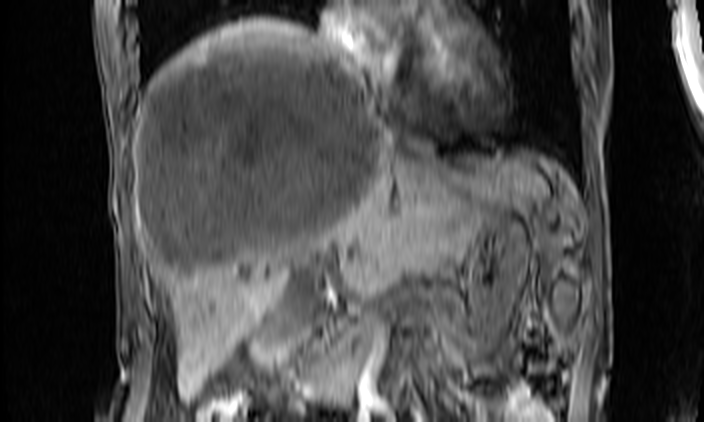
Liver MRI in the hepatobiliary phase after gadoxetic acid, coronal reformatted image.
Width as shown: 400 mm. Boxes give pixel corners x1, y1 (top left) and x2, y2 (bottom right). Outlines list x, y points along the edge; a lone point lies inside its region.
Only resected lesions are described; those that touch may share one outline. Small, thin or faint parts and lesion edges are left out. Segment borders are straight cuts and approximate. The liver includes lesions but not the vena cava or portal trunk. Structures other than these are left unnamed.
The liver occupies outline 239,16 288,16 334,47 403,164 460,179 522,158 547,193 542,205 487,205 471,217 458,263 396,279 383,294 350,294 333,248 295,257 267,320 186,404 172,302 136,241 132,138 160,64. The spleen is seen at outline 559,285 570,285 573,290 577,291 577,304 573,307 571,315 565,317 564,326 560,325 564,317 556,315 556,291. The lesion is seen at outline 231,26 294,26 315,53 353,69 345,77 379,122 379,172 365,199 308,247 167,284 144,246 140,122 154,80, in segment 8 with extension into segment 4, longest diameter 163 mm here, hypointense to the surrounding liver.